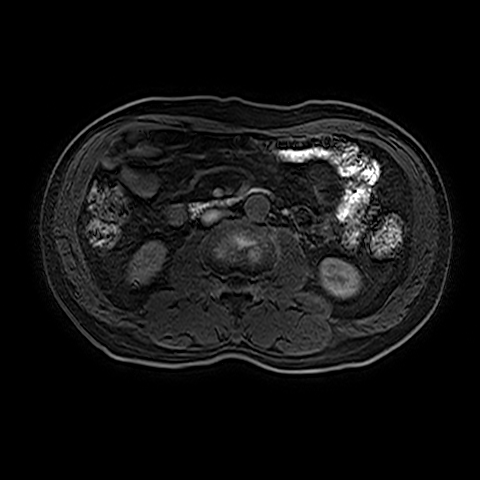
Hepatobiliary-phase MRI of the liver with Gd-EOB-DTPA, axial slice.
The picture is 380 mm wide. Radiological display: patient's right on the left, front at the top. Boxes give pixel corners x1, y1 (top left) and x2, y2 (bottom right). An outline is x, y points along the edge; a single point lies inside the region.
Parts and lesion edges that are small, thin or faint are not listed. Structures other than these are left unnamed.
The right paraspinal muscle group (erector spinae) lies at outline 206,297 228,309 233,317 231,332 225,338 205,344 194,340 185,348 167,347 157,343 142,328 142,319 149,314 174,308 182,300 197,303. The left paraspinal muscle group (erector spinae) lies at outline 261,302 270,302 279,308 296,310 306,315 320,315 327,321 332,332 328,342 317,352 300,355 283,353 277,347 268,349 255,345 245,331 244,317 250,307.